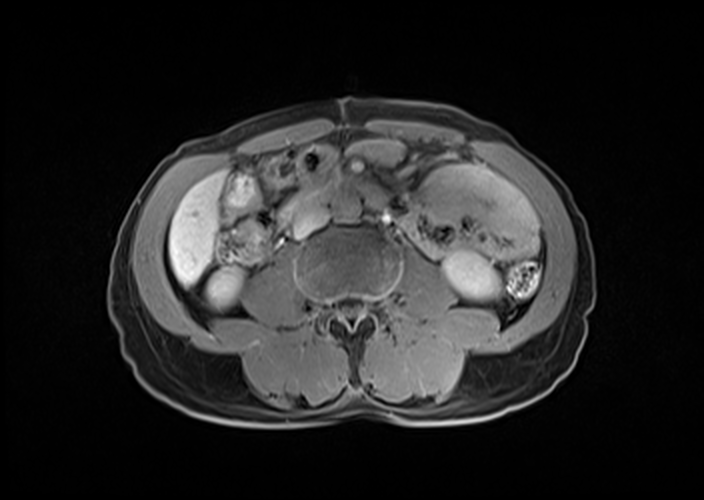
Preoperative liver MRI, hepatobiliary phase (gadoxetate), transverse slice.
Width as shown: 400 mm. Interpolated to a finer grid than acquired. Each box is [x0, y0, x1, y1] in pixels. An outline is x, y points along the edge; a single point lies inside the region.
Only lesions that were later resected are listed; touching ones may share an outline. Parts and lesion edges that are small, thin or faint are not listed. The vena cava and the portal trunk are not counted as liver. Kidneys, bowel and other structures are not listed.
The liver lies at [170, 174, 227, 285]. The right paraspinal muscle group occupies [244, 334, 345, 407]. Left paraspinal muscle group: [364, 332, 459, 399].